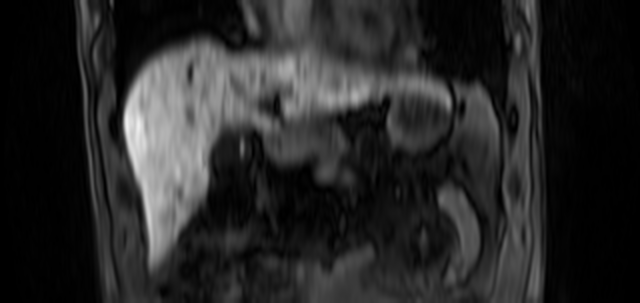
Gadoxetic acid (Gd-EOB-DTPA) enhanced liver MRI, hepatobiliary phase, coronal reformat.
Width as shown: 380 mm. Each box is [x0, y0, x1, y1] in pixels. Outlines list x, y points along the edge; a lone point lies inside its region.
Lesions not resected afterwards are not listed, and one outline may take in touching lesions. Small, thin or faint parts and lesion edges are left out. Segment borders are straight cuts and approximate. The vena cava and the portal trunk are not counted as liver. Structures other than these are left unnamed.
{"liver": "outline 193,35 206,35 225,51 333,56 347,66 414,71 447,84 442,90 373,95 344,110 321,110 298,120 284,114 283,86 267,90 257,109 271,124 266,130 223,125 215,132 203,195 189,208 175,241 151,262 142,188 126,145 126,102 146,61"}
No lesion that was later resected is cut by this slice.